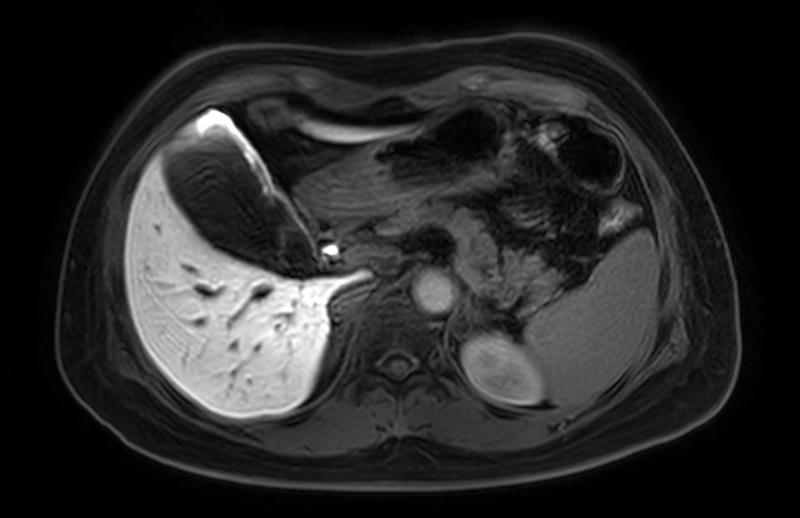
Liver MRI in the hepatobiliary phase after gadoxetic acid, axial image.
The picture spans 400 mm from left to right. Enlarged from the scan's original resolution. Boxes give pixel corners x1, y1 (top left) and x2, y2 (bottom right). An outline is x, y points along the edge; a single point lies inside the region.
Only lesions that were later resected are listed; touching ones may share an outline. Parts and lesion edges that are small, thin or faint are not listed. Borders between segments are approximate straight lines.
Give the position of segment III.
Outline 306,122 319,122 344,128 363,128 364,130 401,128 408,124 413,124 415,127 411,131 396,133 389,137 378,137 371,141 354,143 353,141 332,141 318,137 304,129.
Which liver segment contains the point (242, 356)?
Segment VI.
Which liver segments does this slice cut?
Segments III, V and VI.
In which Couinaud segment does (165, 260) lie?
Segment V.